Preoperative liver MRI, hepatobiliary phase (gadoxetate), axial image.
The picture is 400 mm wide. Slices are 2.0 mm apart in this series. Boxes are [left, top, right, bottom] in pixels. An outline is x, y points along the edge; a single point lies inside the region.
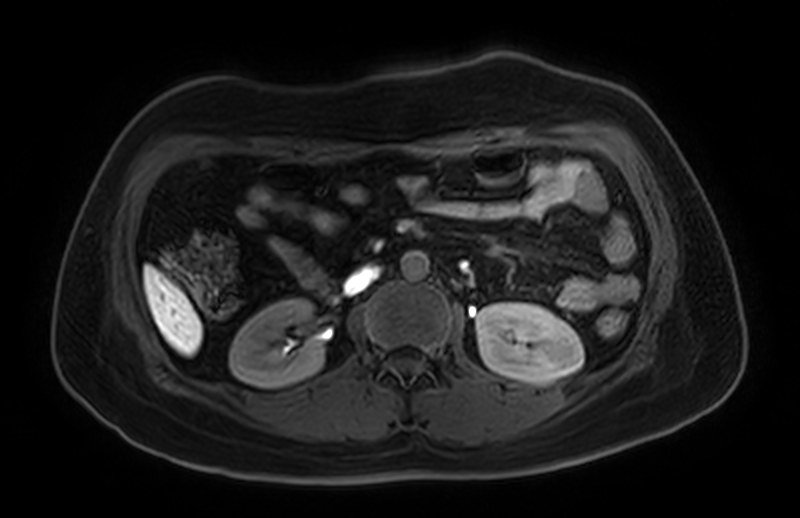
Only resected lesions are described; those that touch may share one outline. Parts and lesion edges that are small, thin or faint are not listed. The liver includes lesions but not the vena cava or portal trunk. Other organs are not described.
The liver lies at outline 148,266 185,296 201,324 199,345 191,353 174,347 154,317 144,283 144,270. The right paraspinal musculature lies at outline 342,378 361,380 365,386 363,397 366,400 372,399 374,384 401,398 397,413 385,422 385,431 381,435 354,437 346,433 341,437 332,437 288,429 248,411 250,398 305,400. The left paraspinal musculature occupies outline 458,378 536,396 559,388 563,401 537,425 511,435 494,435 484,427 483,439 466,445 432,431 430,418 416,417 412,407 418,390 453,388.